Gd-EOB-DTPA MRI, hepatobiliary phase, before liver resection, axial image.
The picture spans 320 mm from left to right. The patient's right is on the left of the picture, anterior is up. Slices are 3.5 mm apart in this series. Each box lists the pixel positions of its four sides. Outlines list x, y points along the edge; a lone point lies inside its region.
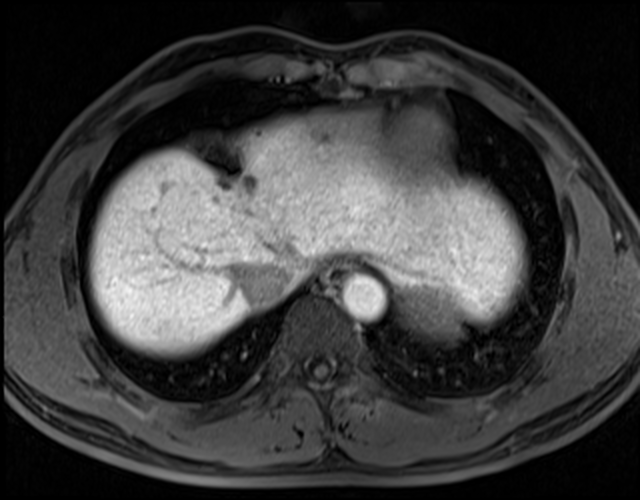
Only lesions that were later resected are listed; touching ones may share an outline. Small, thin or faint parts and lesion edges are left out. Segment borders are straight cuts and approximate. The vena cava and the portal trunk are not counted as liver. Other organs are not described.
Liver: outline (284, 124) (357, 150) (406, 188) (491, 196) (519, 242) (505, 301) (478, 317) (443, 287) (398, 283) (371, 255) (334, 249) (302, 257) (299, 279) (279, 257) (246, 261) (243, 315) (197, 347) (168, 353) (124, 339) (92, 277) (116, 184) (150, 156) (183, 152) (222, 190) (249, 186) (246, 140).